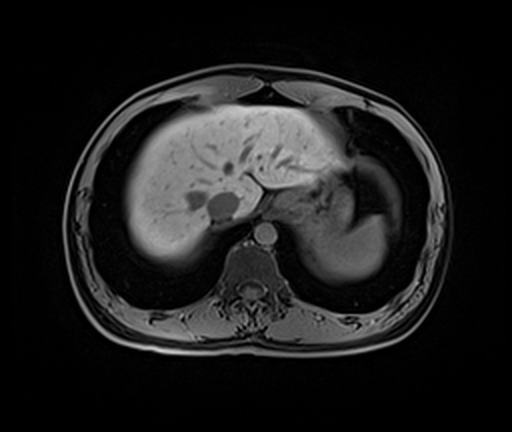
Hepatobiliary-phase MRI of the liver with Gd-EOB-DTPA, transverse slice.
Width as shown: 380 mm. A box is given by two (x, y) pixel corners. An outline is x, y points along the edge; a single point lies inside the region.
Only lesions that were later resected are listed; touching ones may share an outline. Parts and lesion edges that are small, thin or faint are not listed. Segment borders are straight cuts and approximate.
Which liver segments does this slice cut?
S1, S2, S4, S7 and S8.
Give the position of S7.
Outline (130, 190) (148, 194) (189, 196) (198, 204) (205, 204) (209, 223) (187, 255) (158, 257) (148, 253) (136, 241) (130, 227).
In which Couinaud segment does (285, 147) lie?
S2.
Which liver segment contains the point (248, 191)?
S1.